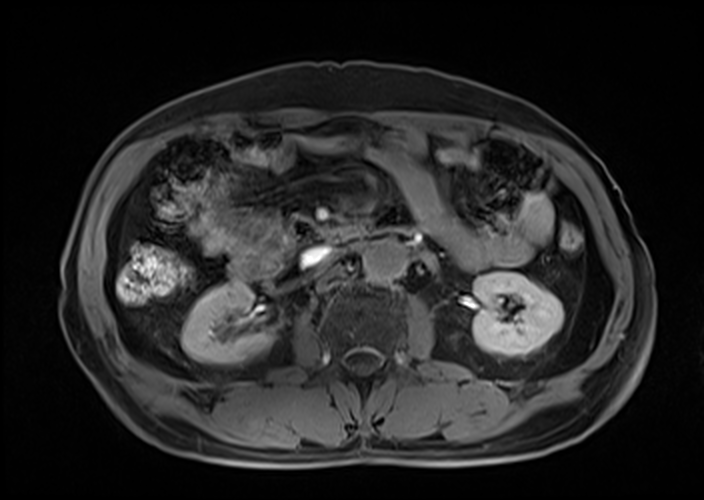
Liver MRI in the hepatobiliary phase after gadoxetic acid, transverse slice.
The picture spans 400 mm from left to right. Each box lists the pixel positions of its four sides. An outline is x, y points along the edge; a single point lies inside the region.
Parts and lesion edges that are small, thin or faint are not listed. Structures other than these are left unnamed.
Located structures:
- Right paraspinal musculature: left=214, top=388, right=359, bottom=447
- Left paraspinal musculature: left=370, top=382, right=517, bottom=441